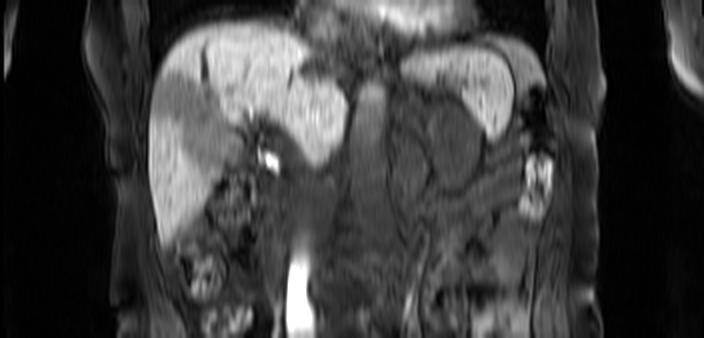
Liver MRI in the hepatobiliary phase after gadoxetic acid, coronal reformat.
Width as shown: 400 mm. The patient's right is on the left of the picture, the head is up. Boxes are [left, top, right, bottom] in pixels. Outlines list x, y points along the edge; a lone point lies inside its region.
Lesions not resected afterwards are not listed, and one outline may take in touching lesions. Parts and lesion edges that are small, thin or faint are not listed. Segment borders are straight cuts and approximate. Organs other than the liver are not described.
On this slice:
- Segment 1: (315, 116)
- Segment 2: (483, 79)
- Segment 3: (494, 121)
- Segment 5: (182, 161)
- Segment 8: (225, 68)
No resected lesion lies on this slice.